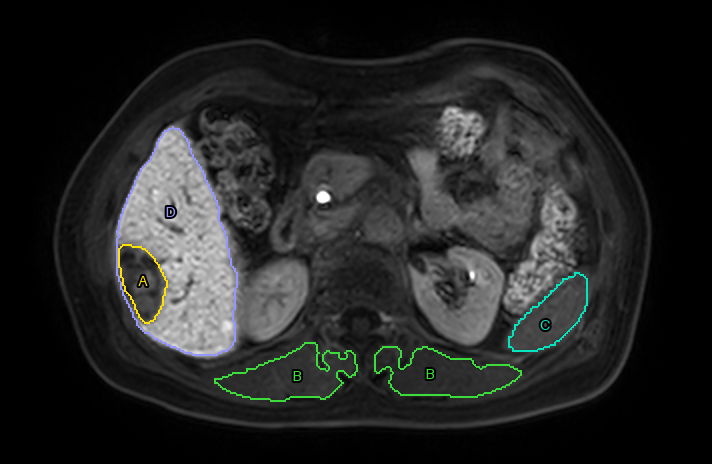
Hepatobiliary-phase MRI of the liver with Gd-EOB-DTPA, axial slice, with regions outlined and lettered.
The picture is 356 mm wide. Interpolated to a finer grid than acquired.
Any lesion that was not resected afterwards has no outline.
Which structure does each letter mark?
A: liver lesion (later resected)
B: back muscle group (paraspinal)
C: spleen
D: liver